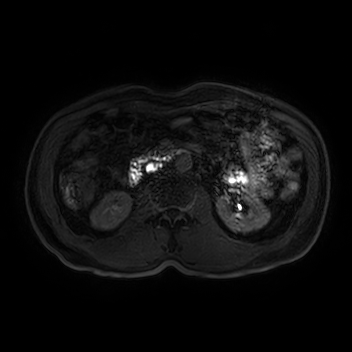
Gadoxetic acid (Gd-EOB-DTPA) enhanced liver MRI, hepatobiliary phase, transverse slice.
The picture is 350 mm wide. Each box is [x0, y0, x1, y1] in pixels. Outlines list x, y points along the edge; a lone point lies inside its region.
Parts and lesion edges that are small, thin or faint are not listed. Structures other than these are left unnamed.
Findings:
- Right paraspinal muscle group: [94, 226, 168, 265]
- Left paraspinal muscle group: [180, 225, 255, 268]